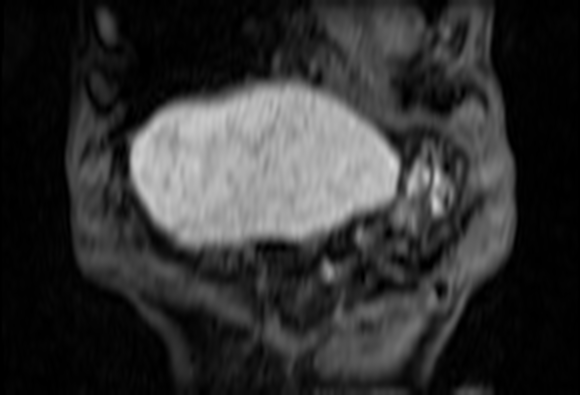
Hepatobiliary-phase MRI of the liver with Gd-EOB-DTPA, coronal reformatted image.
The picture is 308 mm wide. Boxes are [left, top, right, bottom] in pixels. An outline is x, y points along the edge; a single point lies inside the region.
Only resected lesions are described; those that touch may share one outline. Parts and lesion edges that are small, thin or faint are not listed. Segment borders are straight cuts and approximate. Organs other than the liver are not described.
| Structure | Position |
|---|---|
| S2 | outline 255,86 308,86 311,92 324,92 327,99 338,99 357,119 370,125 383,143 136,143 145,131 154,132 157,125 164,125 179,105 210,105 213,99 236,99 239,92 252,92 |
| S3 | outline 135,144 384,144 397,159 397,176 386,203 351,210 340,223 317,229 314,236 243,236 240,243 193,243 183,249 175,230 156,222 136,189 130,162 |
No lesion that was later resected is cut by this slice.